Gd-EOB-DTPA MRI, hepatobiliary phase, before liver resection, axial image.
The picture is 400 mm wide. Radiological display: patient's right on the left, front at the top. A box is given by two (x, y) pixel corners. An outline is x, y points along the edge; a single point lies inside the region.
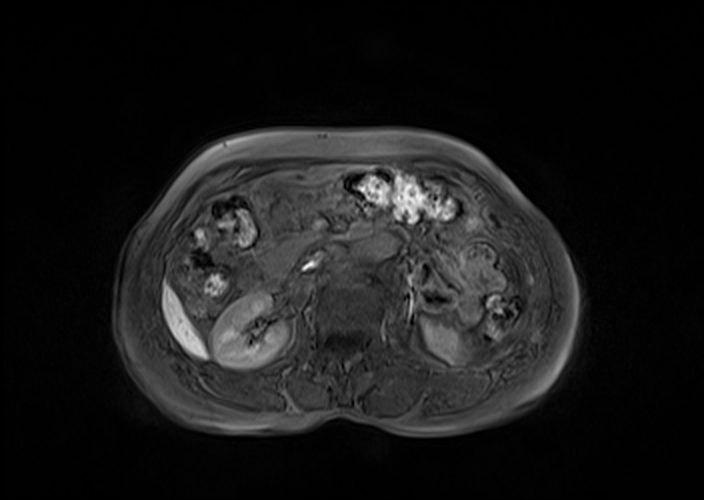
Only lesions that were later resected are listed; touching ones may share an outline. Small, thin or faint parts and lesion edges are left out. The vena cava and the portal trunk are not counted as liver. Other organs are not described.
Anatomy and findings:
- Liver: outline (164, 278) (167, 280) (171, 291) (179, 298) (185, 317) (191, 322) (195, 333) (203, 342) (203, 349) (207, 352) (207, 357) (198, 357) (190, 353) (178, 341) (166, 316) (162, 313) (162, 280)
- Paraspinal muscle group (erector spinae): (262, 392) and (305, 391) and (391, 386)
No lesion that was later resected is cut by this slice.